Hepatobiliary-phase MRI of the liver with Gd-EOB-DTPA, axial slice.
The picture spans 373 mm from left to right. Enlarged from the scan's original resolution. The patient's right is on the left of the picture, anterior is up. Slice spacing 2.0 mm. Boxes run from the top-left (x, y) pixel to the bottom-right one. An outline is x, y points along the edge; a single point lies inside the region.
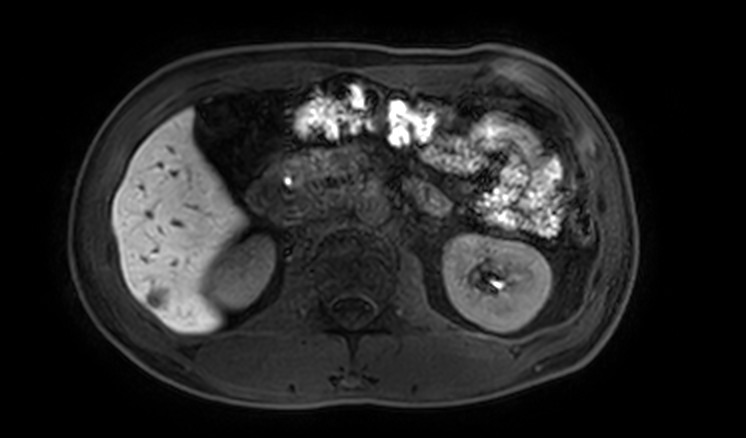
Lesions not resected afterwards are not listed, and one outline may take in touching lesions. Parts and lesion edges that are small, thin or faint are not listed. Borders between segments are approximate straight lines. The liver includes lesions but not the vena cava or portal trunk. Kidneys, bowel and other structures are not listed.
The liver occupies (112, 106) to (247, 333). The right paraspinal musculature lies at (196, 330) to (347, 393). The left paraspinal musculature lies at (360, 328) to (513, 395). Hepatic lesion: (146, 288) to (169, 309), in segment VI, 12 mm across on this slice, hypointense relative to the liver.